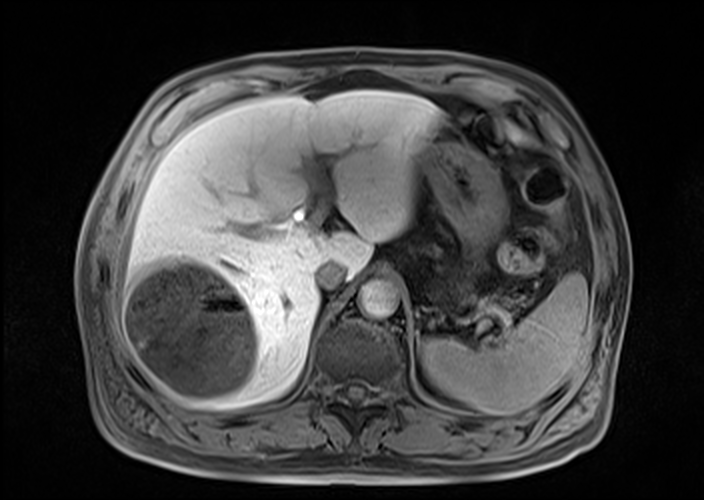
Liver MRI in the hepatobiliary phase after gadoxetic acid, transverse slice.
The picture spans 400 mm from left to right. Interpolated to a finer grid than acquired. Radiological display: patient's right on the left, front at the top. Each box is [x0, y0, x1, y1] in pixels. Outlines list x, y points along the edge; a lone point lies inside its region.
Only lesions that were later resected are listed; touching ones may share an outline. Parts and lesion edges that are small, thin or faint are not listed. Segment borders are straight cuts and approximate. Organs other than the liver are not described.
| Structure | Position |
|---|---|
| segment 1 | outline 340,230 355,232 373,244 369,261 351,281 346,281 348,270 343,265 335,261 318,263 312,251 312,240 316,236 |
| segment 3 | outline 352,90 411,94 437,108 437,119 411,162 407,221 397,233 375,243 358,235 342,213 334,179 334,156 327,151 314,151 312,141 308,102 317,104 328,96 |
| segment 4 | outline 290,96 307,100 313,153 301,166 307,182 305,201 289,217 296,228 301,228 311,238 311,251 319,264 317,269 200,129 200,124 240,104 |
| segment 7 | outline 126,282 313,282 319,301 305,357 295,379 279,395 237,409 194,409 166,397 140,369 124,339 122,306 |
| segment 8 | outline 198,126 315,266 313,281 126,281 136,220 150,182 172,148 |
| liver lesion | outline 168,256 191,256 210,268 217,268 251,302 251,331 257,346 257,363 251,379 237,395 199,401 180,397 150,373 128,345 122,319 128,296 136,280 156,260; lying in segment 7, partly also segment 8; 89 mm across on this slice; hypointense relative to the liver |